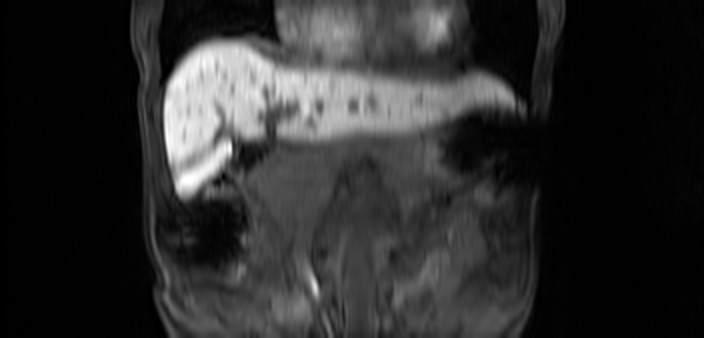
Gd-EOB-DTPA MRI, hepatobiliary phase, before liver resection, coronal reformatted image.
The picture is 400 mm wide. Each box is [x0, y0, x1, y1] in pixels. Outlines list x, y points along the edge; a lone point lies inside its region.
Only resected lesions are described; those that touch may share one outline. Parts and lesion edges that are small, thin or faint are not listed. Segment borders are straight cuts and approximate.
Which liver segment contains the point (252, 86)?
Segment IV.
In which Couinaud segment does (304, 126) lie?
Segment III.
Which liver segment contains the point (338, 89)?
Segment II.
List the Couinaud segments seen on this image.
Segments II, III, IV, V and VIII.
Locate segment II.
Outline 314,69 374,69 377,74 414,74 417,79 492,74 507,90 513,91 513,104 510,110 504,105 485,105 482,110 300,110 318,88.
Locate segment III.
Outline 295,111 479,111 479,114 455,115 453,120 445,120 442,126 433,126 420,136 335,136 332,142 285,142 282,136 276,135 276,128 281,116 292,116.